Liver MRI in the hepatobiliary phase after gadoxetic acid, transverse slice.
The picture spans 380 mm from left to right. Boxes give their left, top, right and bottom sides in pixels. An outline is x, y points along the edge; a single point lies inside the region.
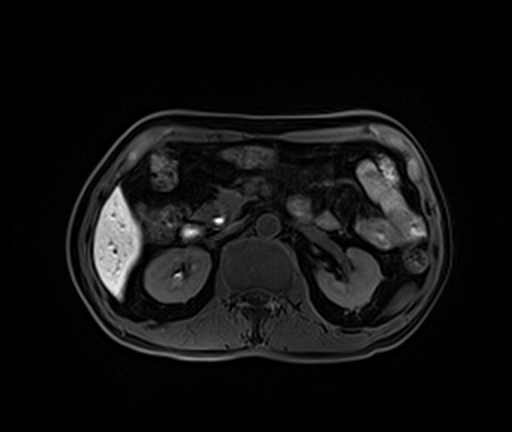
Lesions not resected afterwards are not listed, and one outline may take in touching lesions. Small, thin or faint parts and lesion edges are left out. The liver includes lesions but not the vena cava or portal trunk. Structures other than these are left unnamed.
{"liver": "left=94, top=188, right=139, bottom=297", "spleen": "outline (408, 282) (413, 282) (415, 284) (415, 291) (413, 292) (409, 303) (404, 305) (397, 313) (394, 313) (389, 317) (384, 317) (382, 312) (390, 305) (390, 302) (396, 295) (396, 292)", "right paraspinal muscle group (erector spinae)": "left=152, top=308, right=249, bottom=345", "left paraspinal muscle group (erector spinae)": "outline (284, 304) (289, 304) (300, 314) (319, 324) (328, 334) (369, 334) (371, 337) (361, 345) (339, 351) (288, 351) (285, 347) (276, 349) (270, 345) (270, 340) (264, 333) (264, 324) (268, 318) (279, 316)"}